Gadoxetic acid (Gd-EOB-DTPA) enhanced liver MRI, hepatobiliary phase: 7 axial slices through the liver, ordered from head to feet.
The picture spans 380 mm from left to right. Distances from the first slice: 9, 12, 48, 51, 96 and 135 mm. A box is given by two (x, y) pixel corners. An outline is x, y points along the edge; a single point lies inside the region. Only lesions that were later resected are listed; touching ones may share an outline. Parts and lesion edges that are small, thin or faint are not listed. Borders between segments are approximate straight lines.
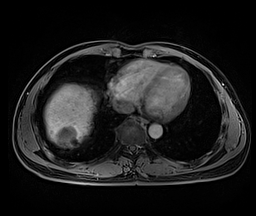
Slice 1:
Cuts S4, S7 and S8. Hepatic lesion 1 at (56, 126)-(78, 147), lying in S7, 36 mm across on this slice, hypointense relative to the liver. Hepatic lesion 2 at (49, 130)-(53, 133), in S8, measuring 7 mm on this slice, hypointense to the surrounding liver.
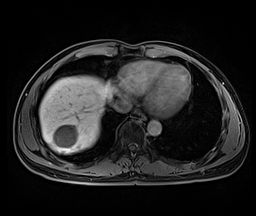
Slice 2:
Cuts S2, S4, S7 and S8. Hepatic lesion 1 at (52, 124)-(78, 147), lying in S7, longest diameter 42 mm here, hypointense relative to the liver.
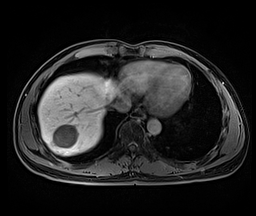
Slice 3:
Cuts S2, S4, S7 and S8. Hepatic lesion 1 at (53, 124)-(78, 147), in S7, 42 mm across on this slice, hypointense to the surrounding liver.
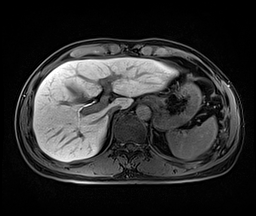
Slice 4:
Cuts S1, S3, S4, S5 and S6.
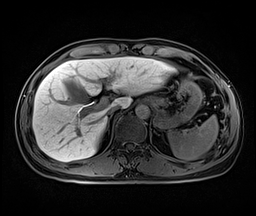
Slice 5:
Cuts S1, S3, S4, S5 and S6.
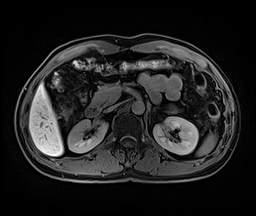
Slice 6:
Cuts S5 and S6.
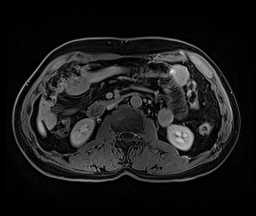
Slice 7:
Cuts the liver.
Overall: hepatic lesion 1 in S7, up to 42 mm across; hepatic lesion 2 in S8, up to 7 mm across; later resected.